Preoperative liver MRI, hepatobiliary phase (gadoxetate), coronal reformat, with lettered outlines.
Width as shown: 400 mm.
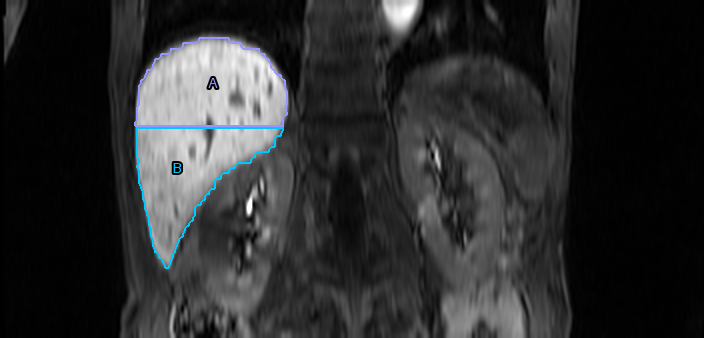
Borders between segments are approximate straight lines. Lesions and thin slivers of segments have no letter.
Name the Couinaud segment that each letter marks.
A: S7
B: S6